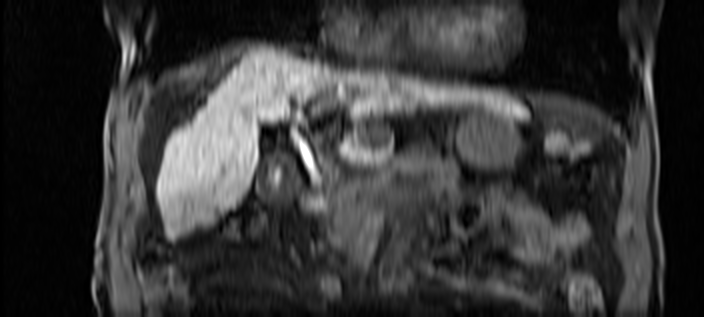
Preoperative liver MRI, hepatobiliary phase (gadoxetate), coronal reconstruction from the axial series.
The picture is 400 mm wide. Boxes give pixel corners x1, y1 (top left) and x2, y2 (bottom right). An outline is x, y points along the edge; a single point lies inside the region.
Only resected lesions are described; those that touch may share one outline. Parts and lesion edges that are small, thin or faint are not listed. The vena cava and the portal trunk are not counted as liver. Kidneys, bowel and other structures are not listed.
The liver occupies outline 254,48 326,63 341,74 376,69 426,79 429,85 497,85 527,107 529,120 507,121 484,105 411,105 380,115 353,115 352,101 342,94 309,94 295,99 280,121 259,122 257,162 241,199 182,237 169,237 158,199 166,144 173,132 192,125 218,85 and point (364, 142). The hepatic lesion occupies outline 361,127 386,127 393,146 388,152 357,152 356,133, measuring 22 mm on this slice, hypointense relative to the liver.